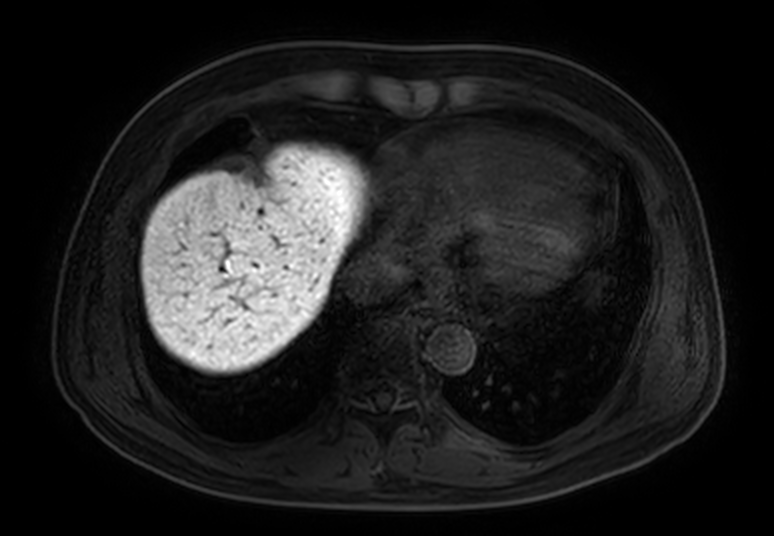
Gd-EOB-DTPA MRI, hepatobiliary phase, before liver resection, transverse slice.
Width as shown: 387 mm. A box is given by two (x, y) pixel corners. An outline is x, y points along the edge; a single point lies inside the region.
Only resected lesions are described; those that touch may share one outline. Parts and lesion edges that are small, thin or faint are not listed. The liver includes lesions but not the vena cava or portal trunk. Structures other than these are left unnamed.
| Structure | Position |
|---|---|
| liver | outline (276, 142) (319, 142) (355, 152) (371, 172) (377, 190) (371, 217) (341, 254) (341, 261) (331, 272) (329, 291) (317, 311) (279, 351) (239, 371) (212, 371) (182, 361) (165, 347) (162, 349) (144, 309) (142, 242) (152, 212) (192, 172) (210, 166) (241, 172) (256, 161) (262, 150) |
This slice passes through no resected lesion.